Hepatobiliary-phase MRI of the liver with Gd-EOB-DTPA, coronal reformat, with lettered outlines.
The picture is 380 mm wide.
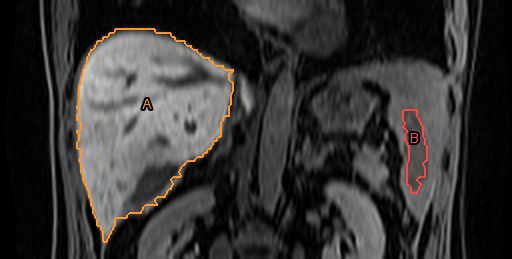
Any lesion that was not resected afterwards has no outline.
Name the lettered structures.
A: liver
B: spleen